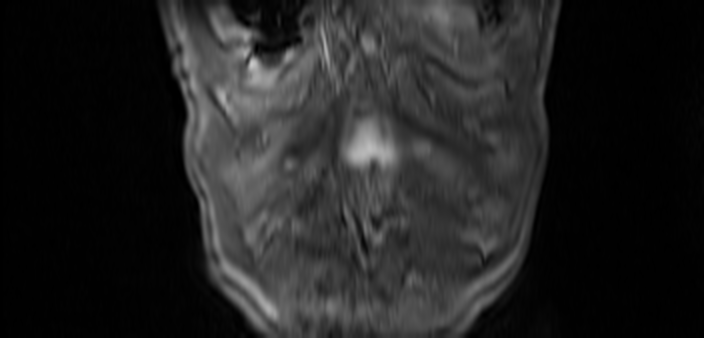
Gd-EOB-DTPA MRI, hepatobiliary phase, before liver resection, coronal reformat.
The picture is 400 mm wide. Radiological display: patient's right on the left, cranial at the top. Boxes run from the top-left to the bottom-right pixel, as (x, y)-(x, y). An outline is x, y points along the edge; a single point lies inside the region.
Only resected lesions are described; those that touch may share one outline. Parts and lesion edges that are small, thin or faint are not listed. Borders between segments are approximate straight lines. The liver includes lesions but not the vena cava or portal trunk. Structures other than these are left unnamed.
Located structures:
- Liver: outline (359, 121) (376, 121) (375, 132) (388, 132) (391, 137) (418, 137) (421, 143) (435, 143) (435, 146) (427, 157) (418, 157) (416, 152) (397, 152) (395, 157) (399, 159) (399, 167) (394, 173) (381, 173) (376, 163) (370, 168) (351, 168) (348, 159) (342, 157) (340, 143) (352, 141)